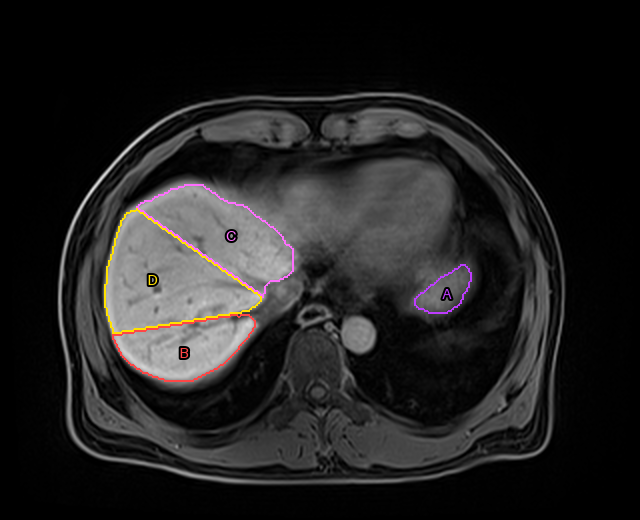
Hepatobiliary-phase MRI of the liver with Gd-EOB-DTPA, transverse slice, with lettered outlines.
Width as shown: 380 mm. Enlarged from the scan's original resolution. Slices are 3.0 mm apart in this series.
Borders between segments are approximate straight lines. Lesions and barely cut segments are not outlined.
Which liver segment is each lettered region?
A: segment II
B: segment VII
C: segment IV
D: segment VIII